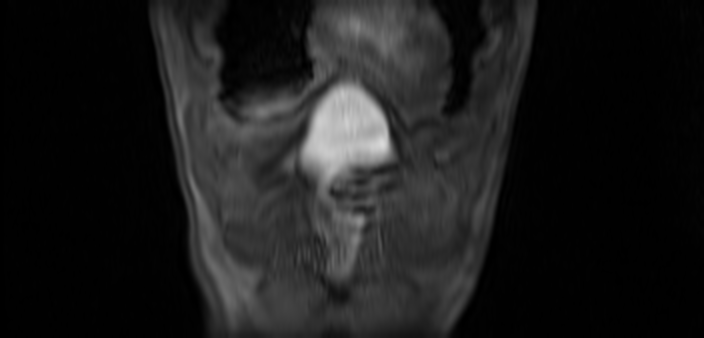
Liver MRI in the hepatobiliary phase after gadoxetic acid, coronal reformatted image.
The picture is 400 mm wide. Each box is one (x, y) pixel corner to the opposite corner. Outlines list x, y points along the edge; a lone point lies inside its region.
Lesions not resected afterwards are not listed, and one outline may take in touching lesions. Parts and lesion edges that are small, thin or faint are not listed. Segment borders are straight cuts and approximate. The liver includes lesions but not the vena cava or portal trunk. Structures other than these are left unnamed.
The liver lies at (280, 85) to (395, 184).
No resected lesion lies on this slice.